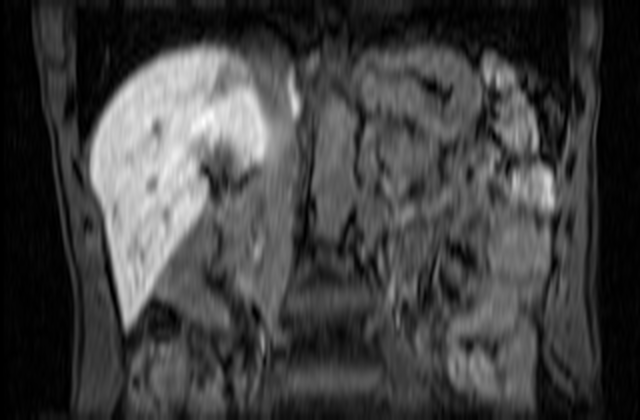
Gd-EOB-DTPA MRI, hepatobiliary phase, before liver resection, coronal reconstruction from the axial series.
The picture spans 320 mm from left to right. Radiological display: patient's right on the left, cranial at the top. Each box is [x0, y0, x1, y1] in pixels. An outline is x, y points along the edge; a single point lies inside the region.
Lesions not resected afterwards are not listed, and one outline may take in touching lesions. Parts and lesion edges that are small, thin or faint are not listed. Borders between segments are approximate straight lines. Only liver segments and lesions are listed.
Couinaud segment I lies at outline 261,118 275,120 275,124 271,127 273,152 267,155 266,160 253,160 254,148 250,145 250,140 258,131. Couinaud segment V: outline 94,139 249,140 253,148 247,155 248,167 233,167 234,153 199,162 203,180 209,183 203,208 155,274 132,328 124,327 120,313 106,218 92,180. Couinaud segment VIII occupies outline 171,49 222,49 225,68 234,70 237,77 249,78 261,106 252,139 94,138 98,120 112,103 114,92 120,91 137,70 154,63 157,56 168,56.
No resected lesion lies on this slice.